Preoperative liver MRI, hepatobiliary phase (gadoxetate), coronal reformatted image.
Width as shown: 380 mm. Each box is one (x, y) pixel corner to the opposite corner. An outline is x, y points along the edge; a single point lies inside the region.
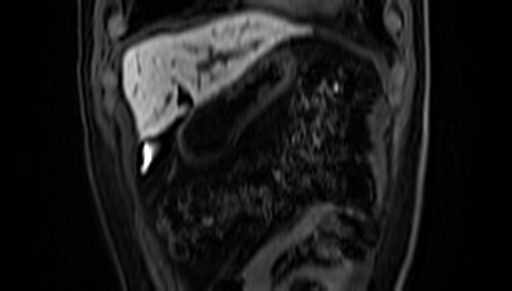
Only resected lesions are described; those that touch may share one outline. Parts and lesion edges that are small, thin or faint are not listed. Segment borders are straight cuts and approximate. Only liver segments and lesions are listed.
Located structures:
- S2: (238, 40)
- S3: (204, 84)
- S4: (153, 70)
No resected lesion lies on this slice.